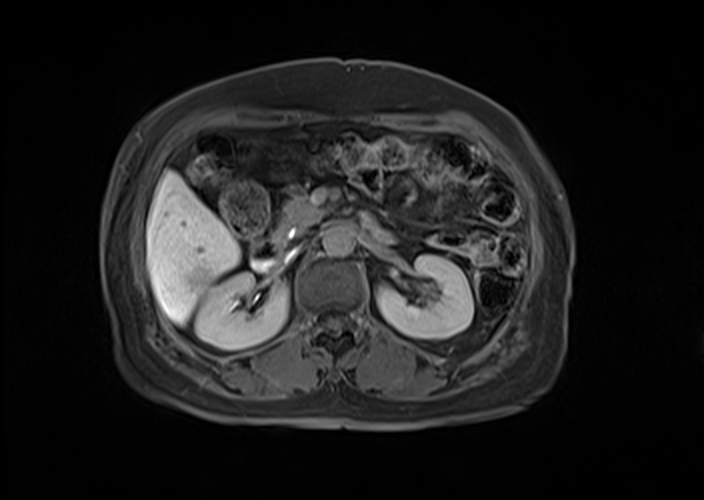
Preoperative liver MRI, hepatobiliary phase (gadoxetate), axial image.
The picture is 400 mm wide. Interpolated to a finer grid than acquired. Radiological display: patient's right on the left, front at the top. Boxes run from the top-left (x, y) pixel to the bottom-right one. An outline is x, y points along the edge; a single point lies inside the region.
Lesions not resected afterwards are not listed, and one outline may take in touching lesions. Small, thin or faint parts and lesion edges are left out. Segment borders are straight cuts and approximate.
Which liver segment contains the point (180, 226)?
Segment V (right anterior section, inferior).
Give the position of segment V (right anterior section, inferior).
Outline 170,168 233,236 241,257 146,259 148,212 158,180.
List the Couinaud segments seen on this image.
Segments V and VI.